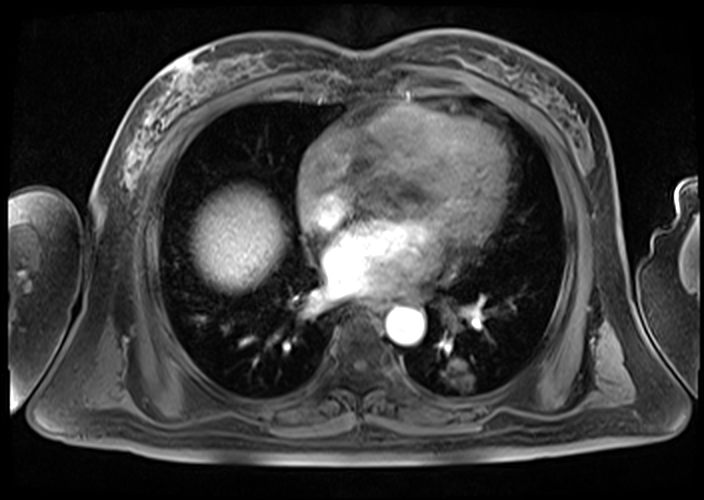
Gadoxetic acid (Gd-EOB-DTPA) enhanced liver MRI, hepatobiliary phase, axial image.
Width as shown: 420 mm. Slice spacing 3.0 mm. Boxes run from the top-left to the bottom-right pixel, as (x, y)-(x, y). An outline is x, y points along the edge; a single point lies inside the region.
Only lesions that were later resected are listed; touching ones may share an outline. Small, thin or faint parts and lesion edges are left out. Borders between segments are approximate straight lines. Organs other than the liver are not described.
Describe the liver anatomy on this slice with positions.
Segment VIII occupies outline (232, 204) (247, 204) (261, 210) (267, 216) (263, 221) (271, 228) (269, 237) (261, 245) (267, 248) (273, 242) (269, 255) (241, 279) (235, 273) (227, 277) (220, 275) (210, 267) (202, 253) (202, 230) (210, 214).
No resected lesion lies on this slice.